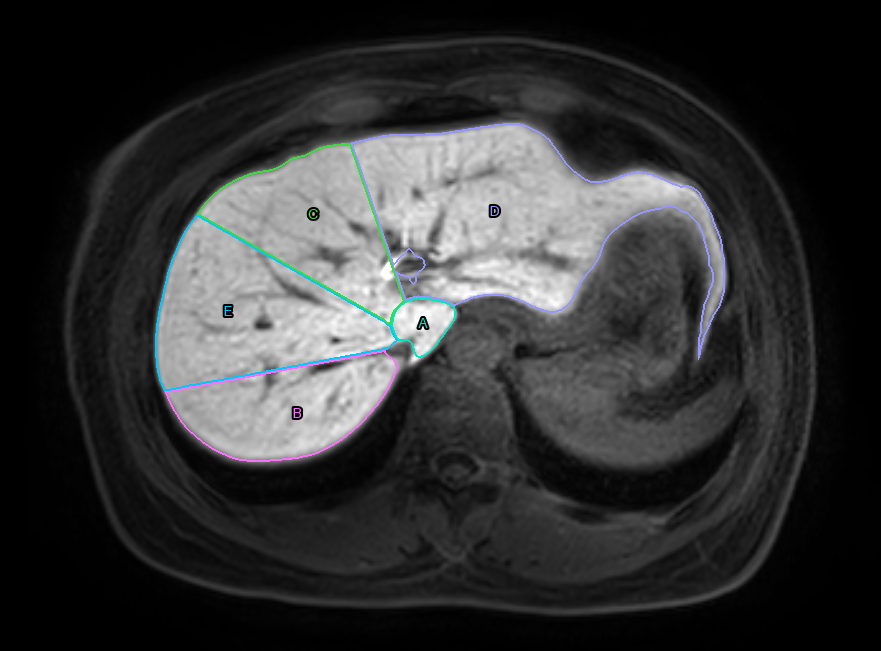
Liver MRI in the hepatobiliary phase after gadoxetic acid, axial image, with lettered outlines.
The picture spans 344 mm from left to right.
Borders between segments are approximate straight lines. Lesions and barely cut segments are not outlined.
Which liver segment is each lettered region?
A: Couinaud segment I
B: Couinaud segment VII
C: Couinaud segment IV
D: Couinaud segment II
E: Couinaud segment VIII